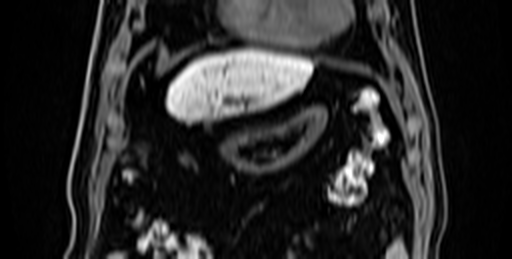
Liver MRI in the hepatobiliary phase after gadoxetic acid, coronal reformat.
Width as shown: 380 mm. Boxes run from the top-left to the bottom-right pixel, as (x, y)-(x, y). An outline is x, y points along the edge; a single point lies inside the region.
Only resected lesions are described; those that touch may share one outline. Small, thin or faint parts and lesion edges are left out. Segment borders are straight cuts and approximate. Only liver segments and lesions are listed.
Couinaud segment II: outline (250, 45) (277, 45) (279, 49) (289, 49) (291, 53) (303, 53) (305, 57) (311, 57) (313, 67) (309, 79) (304, 84) (190, 84) (194, 79) (194, 61) (198, 61) (200, 57) (218, 57) (228, 49) (248, 49). Couinaud segment III lies at outline (189, 85) (301, 85) (301, 87) (292, 96) (285, 96) (275, 108) (261, 108) (259, 112) (241, 112) (239, 116) (217, 116) (215, 120) (193, 120) (186, 128) (184, 122) (176, 120) (176, 118) (181, 113) (186, 112) (186, 94). Couinaud segment IV occupies outline (188, 65) (193, 65) (193, 79) (189, 82) (185, 94) (185, 112) (175, 117) (166, 112) (168, 102) (164, 99) (164, 94) (172, 91) (172, 86) (176, 83) (174, 78).
No lesion that was later resected is cut by this slice.